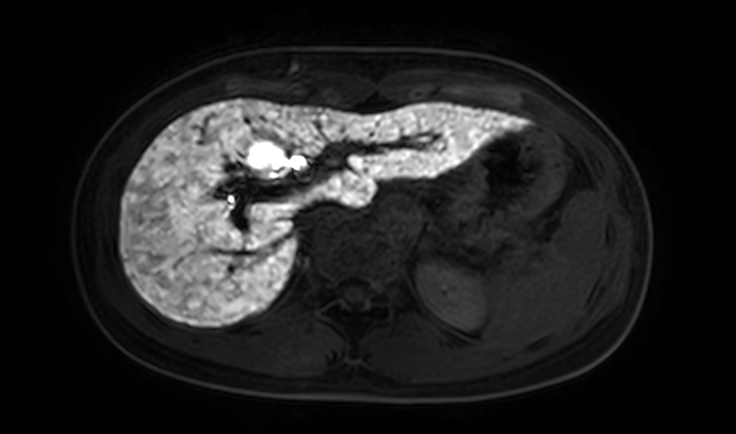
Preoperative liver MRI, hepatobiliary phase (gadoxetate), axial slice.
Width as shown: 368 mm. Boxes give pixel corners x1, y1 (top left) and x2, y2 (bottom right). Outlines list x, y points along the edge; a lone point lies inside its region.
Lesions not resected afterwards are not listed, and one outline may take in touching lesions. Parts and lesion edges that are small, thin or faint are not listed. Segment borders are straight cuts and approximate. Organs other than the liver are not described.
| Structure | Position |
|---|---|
| segment 1 | outline 348,168 363,170 375,178 375,193 367,203 350,205 347,201 308,201 308,192 316,184 325,182 334,172 343,172 |
| segment 3 | outline 424,104 507,114 527,122 529,127 494,137 433,179 372,177 346,161 364,151 361,143 351,139 326,143 320,112 381,116 |
| segment 4 | outline 258,100 284,108 317,110 325,145 317,153 300,153 269,137 248,141 214,107 230,102 |
| segment 5 | outline 208,106 213,106 251,142 247,159 230,169 215,190 217,201 227,204 229,223 243,232 250,225 250,210 254,206 297,200 291,227 122,261 118,249 120,216 134,170 162,132 |
| segment 6 | outline 286,228 291,228 291,239 295,242 293,265 277,297 251,321 227,327 182,325 150,307 126,277 124,262 |
No lesion that was later resected is cut by this slice.